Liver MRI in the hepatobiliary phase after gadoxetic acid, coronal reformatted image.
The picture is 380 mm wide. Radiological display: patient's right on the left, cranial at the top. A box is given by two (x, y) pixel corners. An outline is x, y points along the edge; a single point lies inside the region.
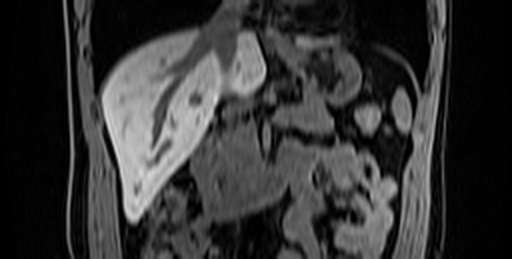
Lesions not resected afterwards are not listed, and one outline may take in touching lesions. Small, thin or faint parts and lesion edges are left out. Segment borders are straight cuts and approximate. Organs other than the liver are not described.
{"Couinaud segment I": "outline (239, 32) (253, 33) (265, 65) (265, 75) (259, 87) (248, 96) (239, 96) (236, 92) (222, 87) (222, 77) (232, 63)", "Couinaud segment II": "(307, 42)", "Couinaud segment V": "outline (150, 93) (191, 93) (190, 105) (201, 105) (202, 93) (215, 93) (213, 112) (199, 140) (193, 141) (170, 116) (160, 112)", "Couinaud segment VI": "outline (105, 93) (149, 93) (159, 112) (170, 117) (195, 142) (187, 156) (155, 191) (149, 205) (141, 211) (136, 222) (130, 221) (124, 209) (120, 167) (102, 104)", "Couinaud segment VII": "outline (189, 28) (199, 33) (199, 39) (176, 48) (157, 65) (149, 82) (149, 92) (106, 92) (110, 74) (122, 57) (140, 49) (149, 40) (157, 40) (169, 32) (187, 32)", "Couinaud segment VIII": "outline (193, 40) (197, 41) (195, 47) (199, 53) (206, 53) (211, 49) (219, 57) (221, 84) (215, 92) (150, 92) (150, 82) (158, 65) (170, 53) (182, 49) (184, 45) (190, 45)"}